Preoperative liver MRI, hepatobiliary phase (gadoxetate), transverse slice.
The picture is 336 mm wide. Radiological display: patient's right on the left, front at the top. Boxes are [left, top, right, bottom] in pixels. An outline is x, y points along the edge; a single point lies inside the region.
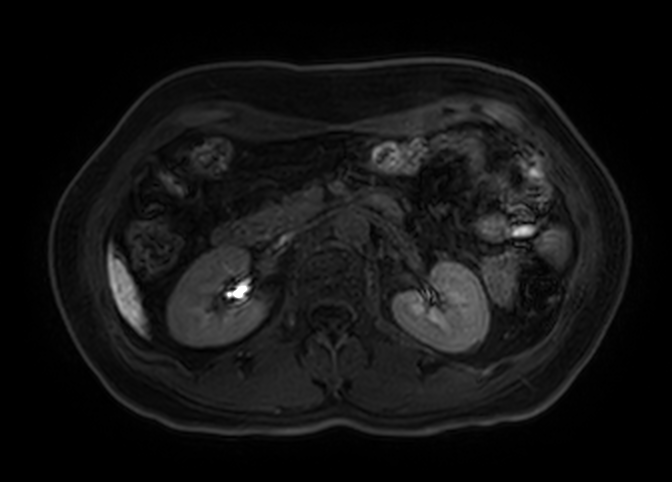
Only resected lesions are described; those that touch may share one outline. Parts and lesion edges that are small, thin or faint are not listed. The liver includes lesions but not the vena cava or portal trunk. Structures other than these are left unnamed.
Liver: outline 110,256 113,256 116,260 121,262 121,265 125,268 125,273 129,276 129,281 135,292 135,299 139,304 141,319 143,320 141,322 141,327 136,327 128,321 128,318 122,313 116,301 114,288 110,281 110,268 108,267.
No resected lesion lies on this slice.